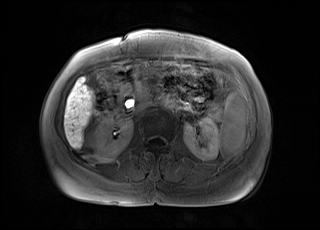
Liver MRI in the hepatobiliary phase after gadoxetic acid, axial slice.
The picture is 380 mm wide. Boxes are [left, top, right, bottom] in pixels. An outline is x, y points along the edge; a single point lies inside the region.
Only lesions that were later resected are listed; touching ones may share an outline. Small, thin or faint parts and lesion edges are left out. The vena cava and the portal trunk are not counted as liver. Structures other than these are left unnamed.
On this slice:
- Liver: outline 81,79 82,79 81,83 91,92 91,106 87,120 81,130 81,144 79,147 74,147 70,144 66,136 64,118 68,97 76,83
- Spleen: outline 231,92 238,92 243,99 245,135 243,142 231,154 223,157 220,154 220,138 226,99
- Right paraspinal musculature: outline 133,156 143,159 149,166 147,174 140,180 131,179 126,174 124,176 127,180 112,180 98,169 100,165 113,163 123,177 125,174 118,167 118,162 122,159 130,160
- Left paraspinal musculature: (183, 169)